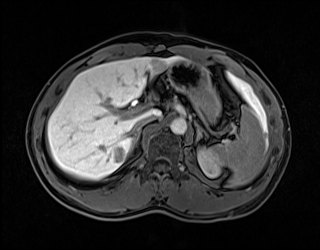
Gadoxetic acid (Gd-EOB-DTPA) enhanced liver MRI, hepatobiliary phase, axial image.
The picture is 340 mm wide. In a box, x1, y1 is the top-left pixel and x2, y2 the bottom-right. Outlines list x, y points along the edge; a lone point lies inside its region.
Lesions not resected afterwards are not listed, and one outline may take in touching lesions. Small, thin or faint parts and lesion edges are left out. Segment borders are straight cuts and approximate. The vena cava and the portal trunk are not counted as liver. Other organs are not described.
Located structures:
- Liver: outline 175,56 180,57 180,59 168,64 163,71 151,73 147,69 140,94 115,108 114,115 120,120 135,119 128,131 130,144 125,158 115,169 98,178 90,178 69,171 58,163 49,141 49,121 71,83 79,74 99,65 119,60 and outline 154,109 155,109 156,110 158,110 160,112 160,114 159,115 154,115 153,114 152,115 149,115 148,116 146,116 145,117 142,117 141,118 139,118 138,119 137,119 140,116 141,116 143,114 146,113 148,111 149,111 150,110 153,110 and outline 227,72 232,74 237,79 244,82 250,87 253,94 258,100 259,104 261,106 261,107 264,112 265,118 266,119 266,129 265,130 264,129 264,126 262,122 261,116 254,108 254,107 245,98 243,94 231,81 231,80 229,78 229,77 227,74
- Spleen: outline 243,107 247,107 260,123 261,130 264,135 264,151 260,163 247,178 241,182 231,183 229,179 234,173 233,171 212,157 209,154 209,150 214,145 229,146 240,140
- Right paraspinal musculature: outline 135,177 137,177 140,188 150,181 155,184 155,194 146,204 138,208 101,209 87,204 82,198 83,195 111,194
- Left paraspinal musculature: outline 166,181 170,181 178,189 182,187 184,181 193,181 208,195 215,198 221,198 228,194 237,193 249,193 250,197 237,205 216,211 180,210 167,203 169,197 164,196
- Lesion 1: outline 117,146 121,146 122,147 123,147 124,151 125,152 125,158 123,160 123,161 119,164 117,164 116,163 114,163 113,162 113,150 115,148 115,147 116,147; in segment VI; longest diameter 20 mm here; hypointense relative to the liver
- Lesion 2: outline 152,58 157,58 161,60 165,60 167,63 167,66 166,67 165,70 161,71 160,72 156,72 155,71 154,71 153,67 151,65 150,65 150,64 149,63 150,59 151,59; measuring 21 mm on this slice; hypointense to the surrounding liver